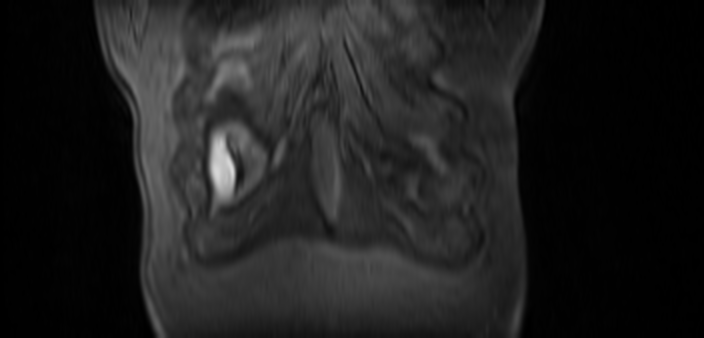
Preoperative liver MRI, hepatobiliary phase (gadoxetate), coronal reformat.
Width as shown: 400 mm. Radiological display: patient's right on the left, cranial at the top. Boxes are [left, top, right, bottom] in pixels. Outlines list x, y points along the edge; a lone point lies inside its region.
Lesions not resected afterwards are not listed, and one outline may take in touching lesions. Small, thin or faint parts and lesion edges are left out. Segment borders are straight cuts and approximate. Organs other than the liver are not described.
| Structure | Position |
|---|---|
| S4 | (223, 170) |